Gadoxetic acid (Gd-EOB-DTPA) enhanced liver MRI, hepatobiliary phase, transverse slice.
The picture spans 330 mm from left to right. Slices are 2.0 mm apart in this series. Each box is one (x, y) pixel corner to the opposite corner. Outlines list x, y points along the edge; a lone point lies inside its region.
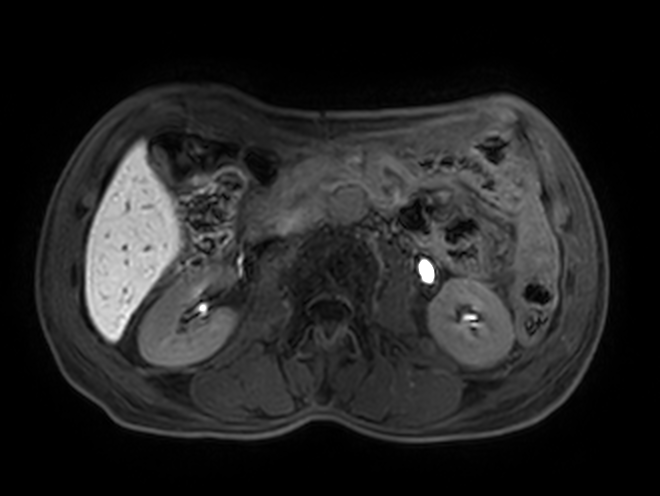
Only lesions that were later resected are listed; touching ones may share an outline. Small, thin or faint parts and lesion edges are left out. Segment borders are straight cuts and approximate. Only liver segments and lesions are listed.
{"segment 5": "(135, 223)", "segment 6": "(113, 291)"}